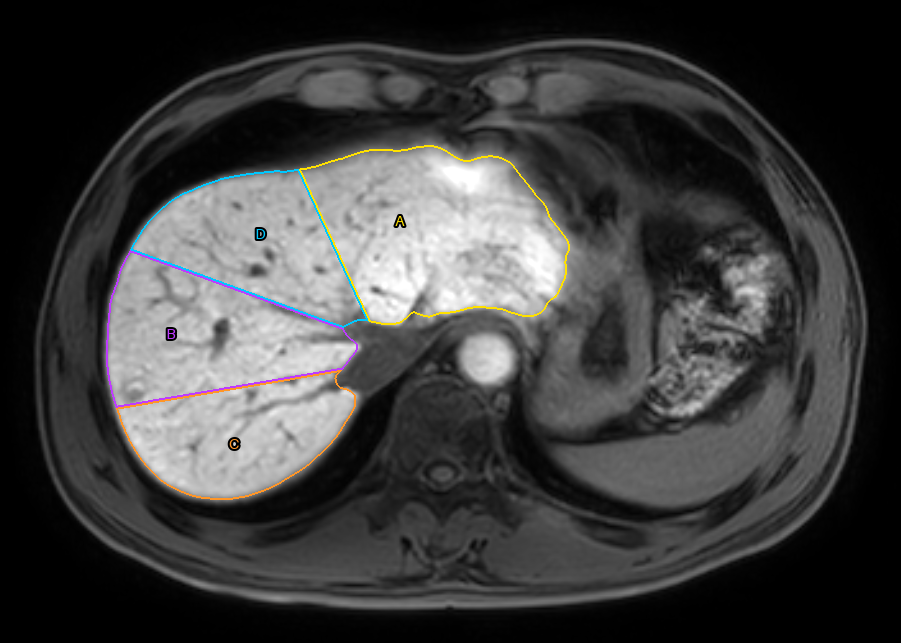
Liver MRI in the hepatobiliary phase after gadoxetic acid, transverse slice, with regions outlined and lettered.
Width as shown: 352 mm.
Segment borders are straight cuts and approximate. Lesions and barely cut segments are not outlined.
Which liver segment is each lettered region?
A: segment 2
B: segment 8
C: segment 7
D: segment 4